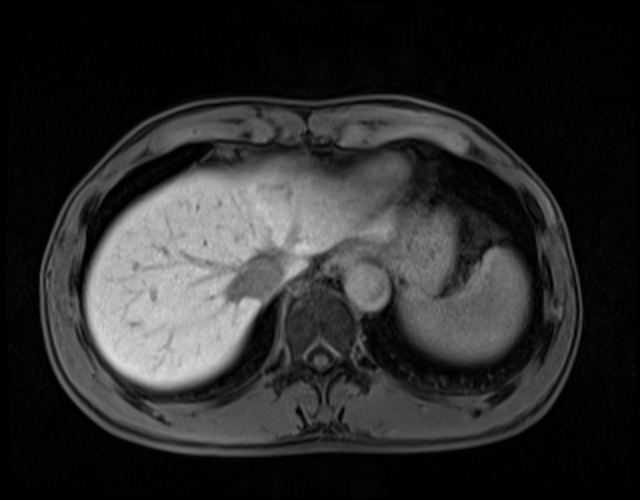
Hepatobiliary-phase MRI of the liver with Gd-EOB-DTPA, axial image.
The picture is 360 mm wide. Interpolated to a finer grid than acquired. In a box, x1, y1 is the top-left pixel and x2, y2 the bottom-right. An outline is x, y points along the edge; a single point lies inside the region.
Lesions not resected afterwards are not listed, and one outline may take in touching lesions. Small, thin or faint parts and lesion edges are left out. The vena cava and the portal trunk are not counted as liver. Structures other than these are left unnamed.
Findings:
- Liver: x1=84 y1=164 x2=393 y2=387
- Spleen: x1=402 y1=248 x2=525 y2=357
This slice passes through no resected lesion.